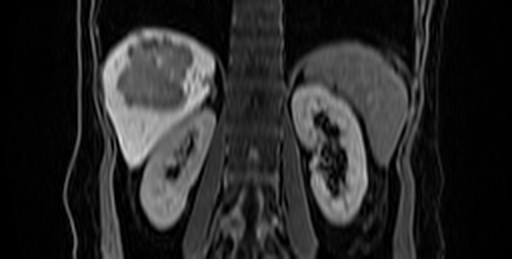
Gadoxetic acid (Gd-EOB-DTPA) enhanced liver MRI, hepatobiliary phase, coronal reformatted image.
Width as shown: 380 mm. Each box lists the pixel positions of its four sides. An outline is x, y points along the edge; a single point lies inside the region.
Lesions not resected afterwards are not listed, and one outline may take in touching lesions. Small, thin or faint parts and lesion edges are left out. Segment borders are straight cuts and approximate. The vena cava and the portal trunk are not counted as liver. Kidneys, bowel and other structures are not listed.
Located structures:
- Liver: outline (133, 28) (162, 28) (164, 32) (180, 32) (182, 36) (196, 40) (203, 49) (211, 53) (213, 71) (209, 74) (211, 79) (207, 91) (199, 104) (181, 120) (177, 120) (166, 133) (162, 133) (147, 150) (142, 161) (136, 165) (129, 165) (122, 152) (116, 126) (108, 112) (104, 91) (104, 69) (110, 53) (127, 36) (132, 35)
- Spleen: outline (347, 40) (379, 53) (403, 86) (405, 108) (386, 161) (378, 160) (366, 118) (350, 98) (332, 80) (306, 79) (306, 65) (314, 53) (330, 49) (332, 45) (334, 48) (344, 45)
- Lesion: outline (133, 28) (142, 28) (146, 36) (164, 32) (175, 45) (191, 45) (193, 59) (185, 74) (189, 82) (189, 99) (177, 112) (126, 108) (118, 95) (116, 78) (122, 65) (130, 63) (126, 45) (132, 45) (138, 39) and outline (205, 77) (210, 77) (211, 79) (209, 83) (207, 84) (204, 88) (201, 88) (200, 87) (200, 82) (202, 81); in segments 6 and 7; 70 mm across on this slice (largest piece); darker than the surrounding parenchyma